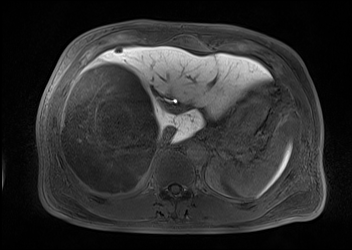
Liver MRI in the hepatobiliary phase after gadoxetic acid, axial image.
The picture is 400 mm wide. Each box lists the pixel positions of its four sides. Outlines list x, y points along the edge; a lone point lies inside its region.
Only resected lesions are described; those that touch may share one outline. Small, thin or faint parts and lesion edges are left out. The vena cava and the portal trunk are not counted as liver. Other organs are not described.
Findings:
- Liver: outline (120, 45) (168, 45) (196, 56) (249, 57) (269, 72) (272, 81) (246, 88) (219, 117) (211, 117) (193, 100) (151, 86) (166, 113) (178, 116) (197, 109) (204, 125) (178, 143) (171, 143) (178, 128) (167, 125) (144, 183) (130, 194) (101, 197) (74, 178) (62, 156) (59, 130) (79, 73) (98, 54) and outline (289, 140) (291, 143) (292, 147) (284, 169) (279, 175) (279, 176) (274, 181) (274, 182) (261, 195) (260, 195) (258, 197) (255, 197) (270, 182) (272, 178) (278, 170) (283, 160) (285, 149)
- Spleen: outline (277, 141) (281, 142) (283, 146) (279, 157) (279, 166) (271, 180) (263, 188) (255, 193) (241, 194) (228, 185) (226, 180) (228, 169) (235, 167) (243, 170) (259, 165) (266, 160) (270, 149)
- Focal liver lesion: outline (107, 62) (121, 63) (141, 77) (152, 96) (156, 114) (161, 124) (161, 136) (155, 156) (150, 162) (144, 176) (131, 192) (102, 194) (90, 189) (70, 170) (59, 145) (60, 128) (71, 89) (80, 79) (84, 71) (92, 66); 152 mm across on this slice; darker than the surrounding parenchyma